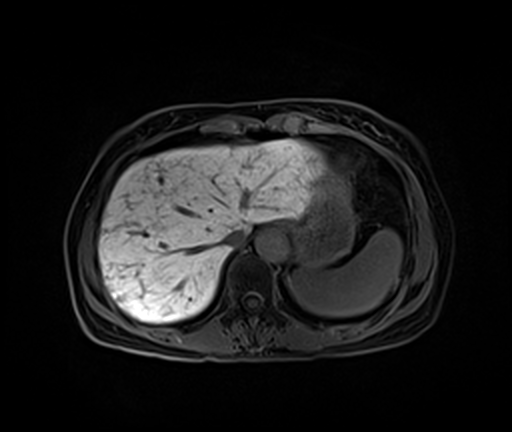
Hepatobiliary-phase MRI of the liver with Gd-EOB-DTPA, transverse slice.
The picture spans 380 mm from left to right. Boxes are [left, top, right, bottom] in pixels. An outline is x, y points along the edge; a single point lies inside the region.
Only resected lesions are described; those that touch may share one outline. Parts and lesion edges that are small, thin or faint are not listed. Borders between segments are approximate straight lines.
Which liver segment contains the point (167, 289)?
Segment VII.
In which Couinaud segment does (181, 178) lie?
Segment IV.
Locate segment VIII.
Outline 116,186 233,229 219,243 213,245 102,271 98,244 102,235 104,212.
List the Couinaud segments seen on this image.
Segments II, IV, VII and VIII.
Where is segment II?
Outline 272,140 297,140 309,146 319,154 325,171 319,178 317,189 309,203 297,217 278,217 259,223 240,221 234,227 200,148 255,146.
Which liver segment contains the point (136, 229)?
Segment VIII.